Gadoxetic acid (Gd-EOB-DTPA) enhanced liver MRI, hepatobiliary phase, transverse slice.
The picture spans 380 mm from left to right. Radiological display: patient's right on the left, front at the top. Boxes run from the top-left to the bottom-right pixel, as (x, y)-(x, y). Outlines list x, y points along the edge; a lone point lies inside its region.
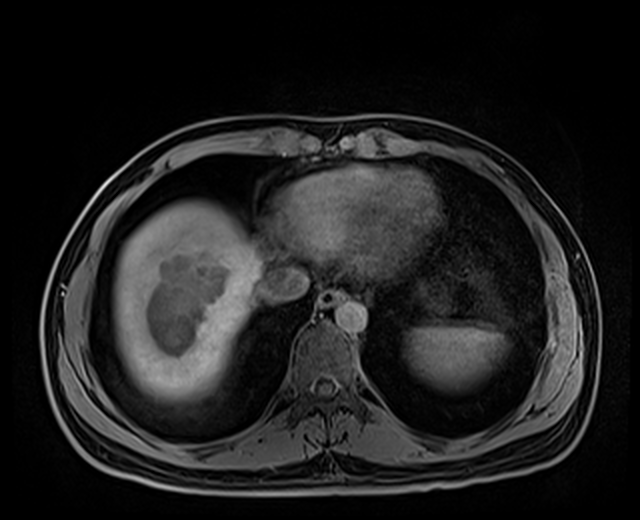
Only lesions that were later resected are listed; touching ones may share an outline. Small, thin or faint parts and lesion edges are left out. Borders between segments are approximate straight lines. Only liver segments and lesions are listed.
Segment IV: outline (180, 204) (207, 204) (221, 210) (253, 250) (259, 262) (257, 273) (210, 249) (160, 217) (162, 212). Segment VII occupies outline (244, 304) (247, 304) (247, 311) (231, 336) (225, 361) (215, 381) (205, 391) (183, 399) (164, 399) (144, 389) (134, 377) (120, 343) (122, 330). Segment VIII: outline (158, 216) (210, 250) (255, 272) (257, 277) (251, 284) (247, 303) (120, 331) (116, 313) (120, 260) (132, 236). The hepatic lesion lies at (146, 252)-(231, 357), located in segment VIII, extending into segment VII, 65 mm across on this slice, hypointense to the surrounding liver.